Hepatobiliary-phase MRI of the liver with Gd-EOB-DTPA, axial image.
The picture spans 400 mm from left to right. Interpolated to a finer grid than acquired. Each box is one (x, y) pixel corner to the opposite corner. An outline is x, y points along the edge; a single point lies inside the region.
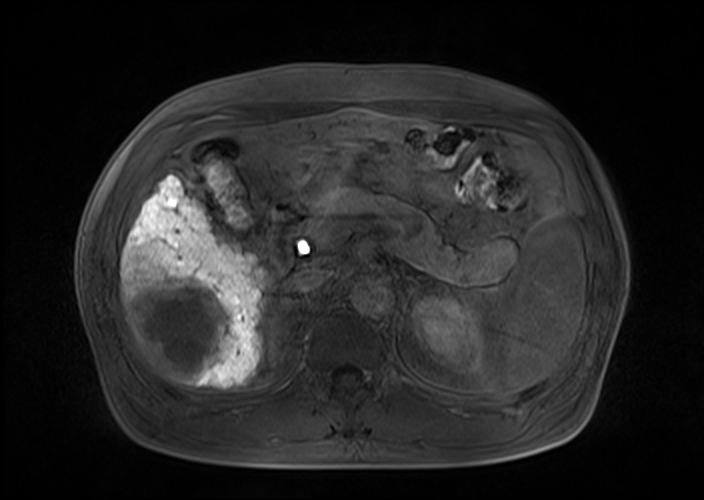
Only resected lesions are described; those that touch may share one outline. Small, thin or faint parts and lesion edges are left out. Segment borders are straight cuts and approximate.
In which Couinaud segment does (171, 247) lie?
Segment 5.
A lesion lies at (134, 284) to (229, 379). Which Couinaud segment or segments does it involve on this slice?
Segment 6.
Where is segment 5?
Outline 170,174 181,180 183,197 189,198 205,214 216,242 241,246 259,260 259,267 265,270 263,287 259,291 222,293 203,289 124,287 122,256 128,236 142,206.
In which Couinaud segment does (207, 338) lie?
Segment 6.
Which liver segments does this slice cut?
Segments 5 and 6.
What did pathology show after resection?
Hepatocellular carcinoma.